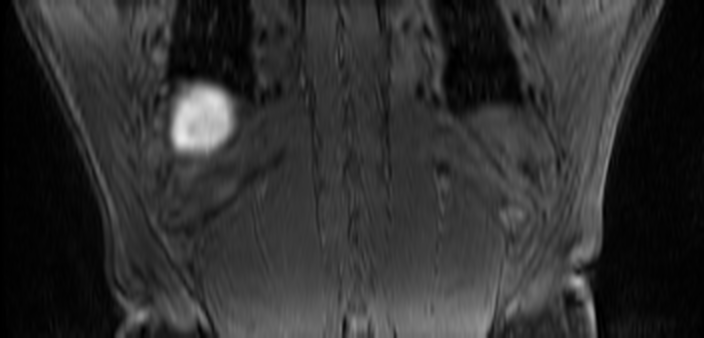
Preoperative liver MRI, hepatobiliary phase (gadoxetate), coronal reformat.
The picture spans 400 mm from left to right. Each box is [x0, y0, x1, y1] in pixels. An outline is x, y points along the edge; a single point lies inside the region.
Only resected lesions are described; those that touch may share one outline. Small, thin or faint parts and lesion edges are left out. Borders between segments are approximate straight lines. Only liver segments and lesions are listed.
Couinaud segment VI: [174, 121, 231, 147]. Couinaud segment VII: [176, 90, 229, 120].
No lesion that was later resected is cut by this slice.